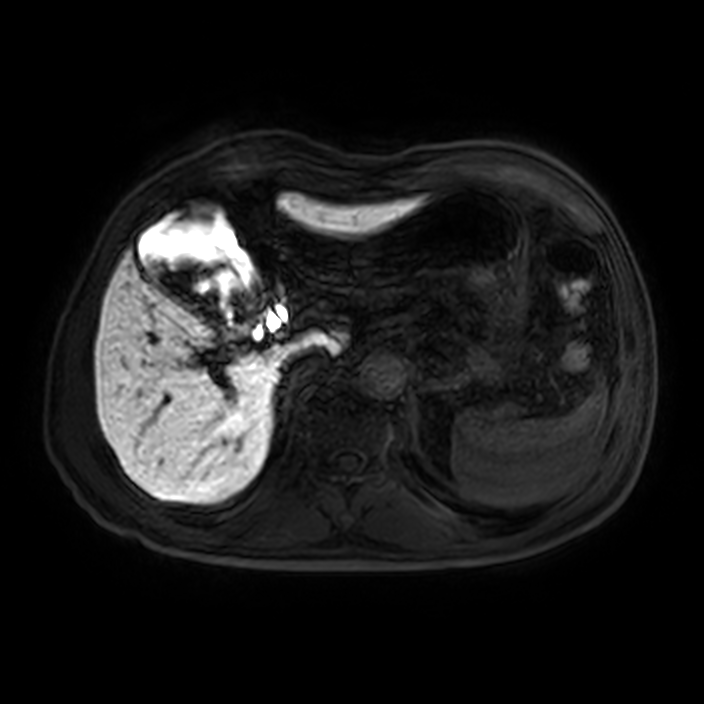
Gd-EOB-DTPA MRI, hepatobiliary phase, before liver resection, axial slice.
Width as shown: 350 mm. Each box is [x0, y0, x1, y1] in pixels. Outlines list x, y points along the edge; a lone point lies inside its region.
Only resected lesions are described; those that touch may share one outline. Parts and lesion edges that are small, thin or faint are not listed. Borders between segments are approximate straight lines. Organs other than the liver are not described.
Segment I: outline 314,332 323,332 324,334 345,334 345,343 343,344 343,347 337,353 330,353 325,347 320,347 319,345 308,345 306,343 306,338 310,334 313,334. Segment III is seen at outline 288,192 301,194 310,200 330,206 389,204 398,200 417,198 420,194 425,197 407,213 371,231 344,233 343,231 318,229 292,217 278,203 280,198. Segment V occupies outline 132,248 139,277 148,288 216,336 242,348 287,350 277,365 206,373 209,379 98,399 96,338 100,320 108,292. Segment VI lies at outline 272,366 275,379 269,396 271,429 265,457 257,473 227,497 194,503 152,495 126,473 104,435 98,400 217,380 234,372.
No resected lesion lies on this slice.